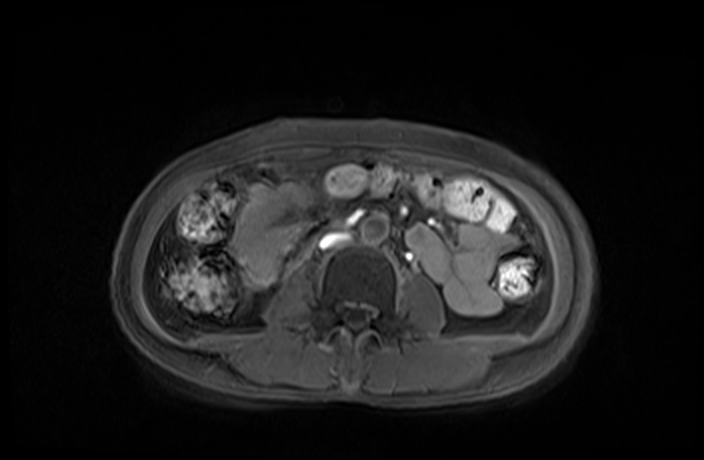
Hepatobiliary-phase MRI of the liver with Gd-EOB-DTPA, axial image.
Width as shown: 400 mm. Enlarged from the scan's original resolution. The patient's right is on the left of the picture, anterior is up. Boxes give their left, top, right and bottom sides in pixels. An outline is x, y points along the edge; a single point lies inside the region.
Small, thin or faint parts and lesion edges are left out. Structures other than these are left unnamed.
The right paraspinal muscle group is seen at left=232, top=332, right=337, bottom=387. The left paraspinal muscle group is seen at left=362, top=338, right=485, bottom=393.